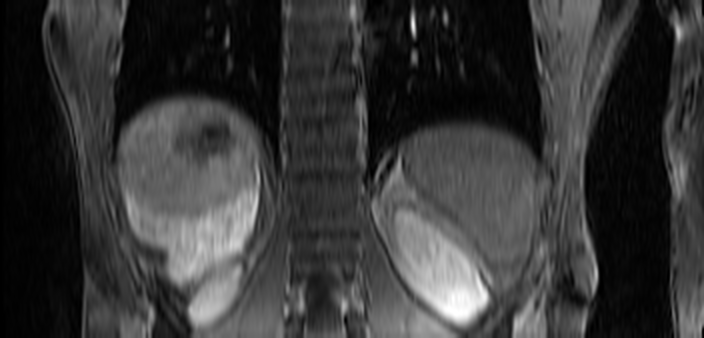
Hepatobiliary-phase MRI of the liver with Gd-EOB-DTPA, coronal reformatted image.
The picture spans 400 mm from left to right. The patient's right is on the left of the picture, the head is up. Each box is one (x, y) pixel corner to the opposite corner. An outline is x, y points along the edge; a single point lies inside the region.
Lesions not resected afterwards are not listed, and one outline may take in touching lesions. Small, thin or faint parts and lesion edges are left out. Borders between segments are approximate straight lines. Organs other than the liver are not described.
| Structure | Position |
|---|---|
| Couinaud segment VI | (191, 233) |
| Couinaud segment VII | (189, 148) |
| lesion | (116, 100) to (257, 216); in Couinaud segment VII, extending into Couinaud segment VI; 83 mm across on this slice; hypointense relative to the liver |